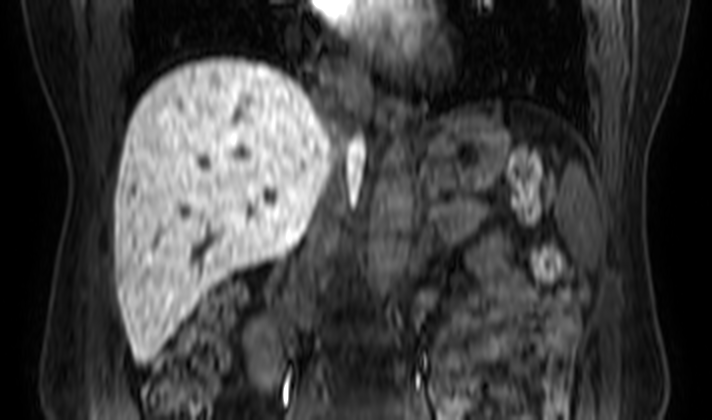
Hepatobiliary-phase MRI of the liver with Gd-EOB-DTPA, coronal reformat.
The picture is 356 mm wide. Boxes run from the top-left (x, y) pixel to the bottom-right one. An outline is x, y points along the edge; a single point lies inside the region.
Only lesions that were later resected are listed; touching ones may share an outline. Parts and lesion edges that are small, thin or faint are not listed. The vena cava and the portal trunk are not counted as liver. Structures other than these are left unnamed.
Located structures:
- Liver: outline 213,56 254,60 290,80 303,93 329,141 329,166 299,238 282,255 235,267 211,283 147,362 137,363 116,282 114,201 124,141 140,101 159,80 185,64 210,60 and outline 355,136 360,136 365,145 365,158 359,190 351,199 346,178 346,145
- Spleen: outline 567,164 581,165 591,198 595,201 597,226 601,229 596,267 580,266 562,234 560,217 556,214 556,201 560,198 562,181 566,178
No lesion that was later resected is cut by this slice.